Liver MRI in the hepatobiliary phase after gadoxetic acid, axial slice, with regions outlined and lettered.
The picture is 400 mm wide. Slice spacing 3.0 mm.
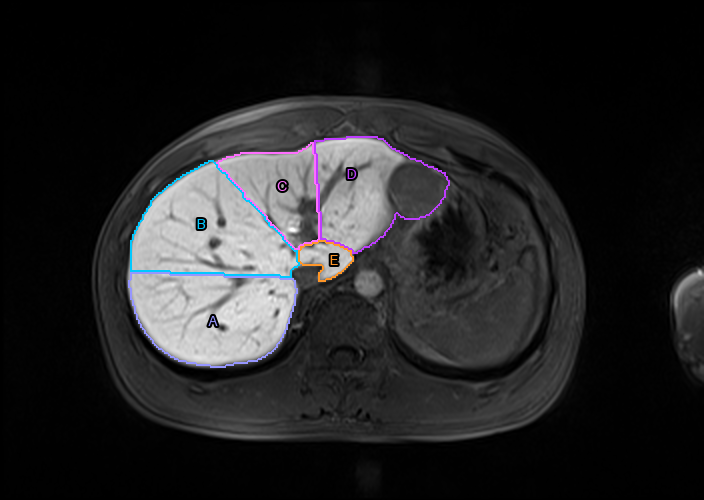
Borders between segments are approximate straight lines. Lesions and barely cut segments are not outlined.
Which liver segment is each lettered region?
A: segment 7
B: segment 8
C: segment 4
D: segment 3
E: segment 1